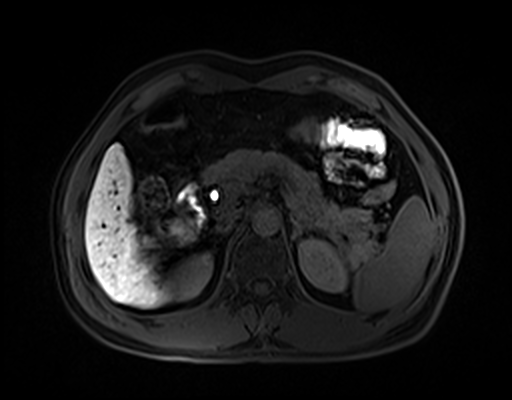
Liver MRI in the hepatobiliary phase after gadoxetic acid, axial slice.
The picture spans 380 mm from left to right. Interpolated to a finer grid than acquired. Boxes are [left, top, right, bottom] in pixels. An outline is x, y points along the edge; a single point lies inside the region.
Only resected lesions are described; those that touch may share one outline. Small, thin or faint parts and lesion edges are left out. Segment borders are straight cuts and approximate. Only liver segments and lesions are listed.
Segment V lies at outline 114,144 121,146 129,168 131,183 125,221 131,226 131,231 86,233 86,212 90,194 102,160 108,148. Segment VI: outline 98,232 131,232 137,257 149,268 153,285 163,294 161,303 151,307 124,303 114,299 104,289 92,271 86,249 86,234.